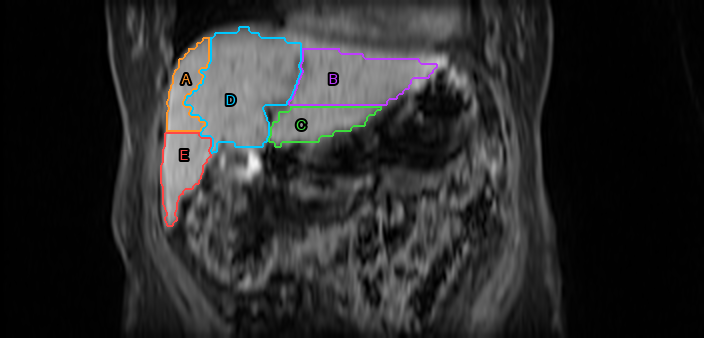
Gadoxetic acid (Gd-EOB-DTPA) enhanced liver MRI, hepatobiliary phase, coronal reformatted image, with lettered outlines.
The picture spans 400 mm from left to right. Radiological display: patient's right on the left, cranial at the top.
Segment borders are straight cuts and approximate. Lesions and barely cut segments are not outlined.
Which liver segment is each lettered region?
A: segment VIII (right anterior section, superior)
B: segment II (left lateral section, superior)
C: segment III (left lateral section, inferior)
D: segment IV (left medial section)
E: segment V (right anterior section, inferior)